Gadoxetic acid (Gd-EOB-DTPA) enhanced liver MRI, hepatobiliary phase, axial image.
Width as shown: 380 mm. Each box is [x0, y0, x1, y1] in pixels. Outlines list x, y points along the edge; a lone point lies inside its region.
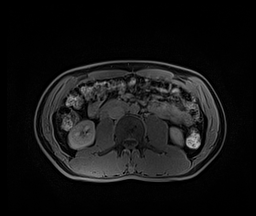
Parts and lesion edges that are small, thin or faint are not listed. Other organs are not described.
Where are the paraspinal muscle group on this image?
The right paraspinal muscle group lies at outline 112,152 116,153 118,158 120,158 124,154 126,154 129,158 129,161 125,165 121,175 93,176 77,172 75,169 71,167 70,161 76,158 85,156 102,157. The left paraspinal muscle group is seen at outline 146,151 150,151 159,156 174,156 179,158 185,158 190,161 190,165 187,170 183,173 164,172 151,175 140,174 136,171 133,163 134,156 135,153 137,152 140,157 143,157.